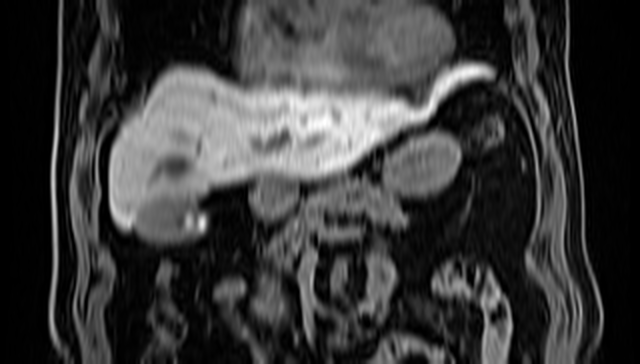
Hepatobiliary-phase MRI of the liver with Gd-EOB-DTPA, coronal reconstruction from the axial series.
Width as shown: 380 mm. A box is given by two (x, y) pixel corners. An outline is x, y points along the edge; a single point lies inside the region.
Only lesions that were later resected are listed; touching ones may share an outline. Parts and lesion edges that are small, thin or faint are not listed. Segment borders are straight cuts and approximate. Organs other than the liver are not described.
Segment II is seen at outline (461, 61) (486, 61) (495, 79) (459, 85) (421, 125) (407, 125) (387, 141) (288, 140) (292, 107) (288, 92) (278, 86) (334, 91) (337, 96) (398, 96) (420, 106) (440, 72). Segment III is seen at outline (287, 141) (387, 142) (387, 145) (380, 146) (378, 151) (369, 151) (346, 176) (327, 176) (324, 181) (299, 181) (296, 186) (267, 186) (264, 177) (274, 175) (268, 158) (278, 155) (278, 142). Segment IV: outline (198, 66) (208, 66) (231, 86) (262, 86) (266, 81) (287, 92) (291, 135) (277, 142) (276, 156) (267, 158) (272, 176) (253, 176) (240, 186) (207, 186) (198, 175). Segment V: outline (108, 167) (197, 167) (197, 175) (203, 178) (209, 190) (192, 206) (181, 206) (178, 211) (139, 211) (129, 231) (119, 232) (108, 205). Segment VIII is seen at outline (167, 66) (197, 66) (197, 166) (108, 166) (110, 137) (114, 135) (118, 122) (137, 101) (144, 99) (156, 77). The liver lesion is seen at outline (171, 152) (180, 152) (183, 157) (187, 158) (189, 163) (187, 170) (191, 173) (190, 176) (171, 176) (168, 168) (160, 165) (161, 162) (168, 160), in segments V and VIII, measuring 20 mm on this slice, darker than the surrounding parenchyma.